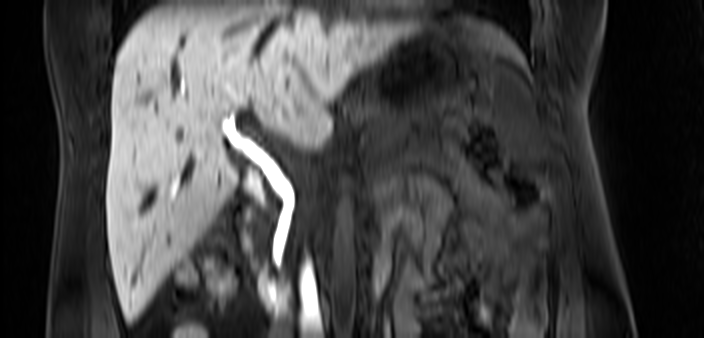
Gadoxetic acid (Gd-EOB-DTPA) enhanced liver MRI, hepatobiliary phase, coronal reconstruction from the axial series.
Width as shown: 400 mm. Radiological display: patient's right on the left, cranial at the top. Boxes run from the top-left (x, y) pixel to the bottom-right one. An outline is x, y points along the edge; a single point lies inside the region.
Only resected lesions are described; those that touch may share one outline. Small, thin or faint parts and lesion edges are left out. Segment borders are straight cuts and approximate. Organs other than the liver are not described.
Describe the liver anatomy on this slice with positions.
Segment I is seen at outline 289,68 296,69 315,98 327,106 331,130 322,147 295,147 280,131 267,131 262,125 266,107. Segment II: (290, 11) to (419, 94). Segment IV is seen at outline 270,5 279,6 283,21 294,21 297,16 299,19 297,30 289,33 289,67 281,75 265,107 265,114 261,116 258,115 258,96 262,88 262,64 270,40. Segment V lies at (106, 127) to (239, 321). Segment VIII: (110, 0) to (269, 126).
No resected lesion lies on this slice.